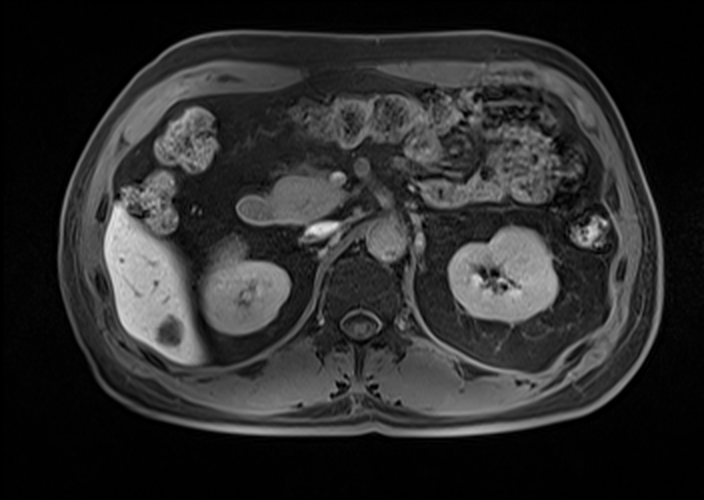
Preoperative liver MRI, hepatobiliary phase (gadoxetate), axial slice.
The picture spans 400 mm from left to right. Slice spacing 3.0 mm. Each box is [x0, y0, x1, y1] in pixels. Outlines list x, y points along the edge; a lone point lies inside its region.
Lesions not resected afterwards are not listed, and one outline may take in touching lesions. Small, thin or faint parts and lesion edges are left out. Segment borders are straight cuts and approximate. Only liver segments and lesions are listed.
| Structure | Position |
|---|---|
| segment V | [104, 204, 177, 271] |
| segment VI | [110, 264, 205, 365] |
No resected lesion lies on this slice.